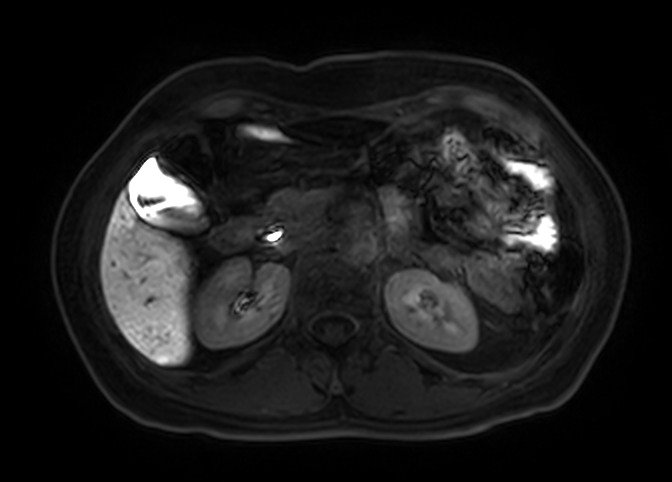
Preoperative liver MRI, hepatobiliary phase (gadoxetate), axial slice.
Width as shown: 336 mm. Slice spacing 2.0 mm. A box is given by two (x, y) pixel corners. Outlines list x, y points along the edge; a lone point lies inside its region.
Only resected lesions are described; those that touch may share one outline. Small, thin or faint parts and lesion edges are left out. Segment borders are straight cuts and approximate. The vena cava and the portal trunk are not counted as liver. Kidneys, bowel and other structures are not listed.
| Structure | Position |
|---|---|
| liver | (102, 192)-(187, 363) |
No resected lesion lies on this slice.